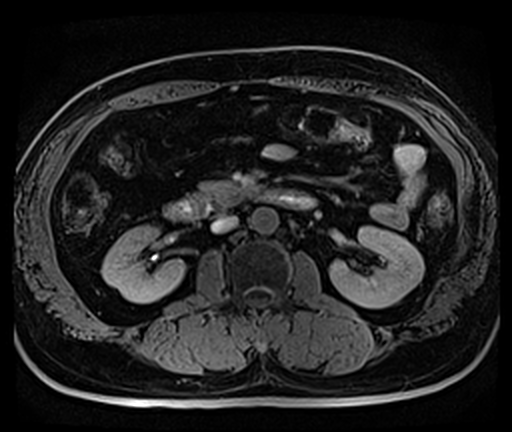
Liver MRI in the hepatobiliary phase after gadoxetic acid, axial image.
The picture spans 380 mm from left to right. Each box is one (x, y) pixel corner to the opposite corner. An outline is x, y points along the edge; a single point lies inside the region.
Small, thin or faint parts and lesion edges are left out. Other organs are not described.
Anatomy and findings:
- Right paraspinal musculature: (142, 314) to (253, 373)
- Left paraspinal musculature: (266, 312) to (371, 373)